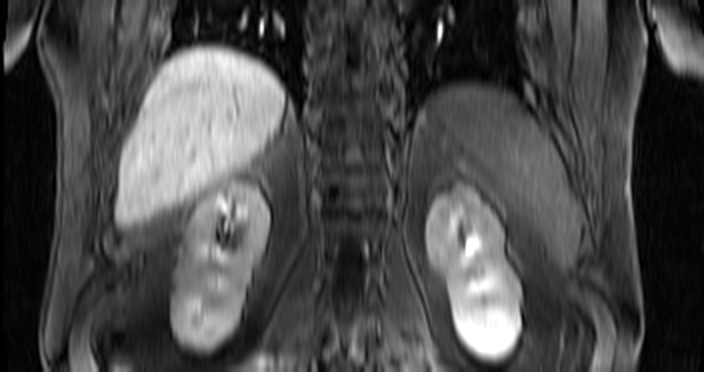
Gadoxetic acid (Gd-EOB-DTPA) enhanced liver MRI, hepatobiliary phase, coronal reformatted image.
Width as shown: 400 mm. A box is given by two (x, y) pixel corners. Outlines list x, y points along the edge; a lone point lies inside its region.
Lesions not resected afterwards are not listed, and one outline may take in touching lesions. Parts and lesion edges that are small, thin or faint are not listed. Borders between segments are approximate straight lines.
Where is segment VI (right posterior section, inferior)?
Outline (140, 110) (282, 110) (283, 114) (275, 138) (267, 140) (246, 168) (231, 168) (220, 179) (205, 179) (186, 202) (159, 208) (152, 220) (115, 226) (118, 164).
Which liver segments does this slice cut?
Segments VI and VII.
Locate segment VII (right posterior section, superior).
Outline (190, 47) (233, 47) (235, 52) (246, 52) (249, 58) (256, 58) (261, 70) (272, 70) (277, 77) (285, 94) (281, 109) (140, 109) (150, 82) (156, 81) (161, 70) (176, 62) (179, 52) (188, 52).
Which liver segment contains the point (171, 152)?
Segment VI (right posterior section, inferior).
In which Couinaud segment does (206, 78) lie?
Segment VII (right posterior section, superior).